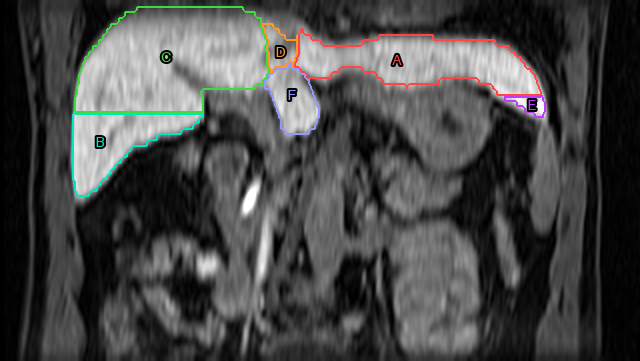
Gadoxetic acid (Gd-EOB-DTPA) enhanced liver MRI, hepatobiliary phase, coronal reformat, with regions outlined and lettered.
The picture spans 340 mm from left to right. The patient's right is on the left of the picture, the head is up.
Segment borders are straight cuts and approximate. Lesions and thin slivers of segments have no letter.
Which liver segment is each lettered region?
A: segment II
B: segment V
C: segment VIII
D: segment IV
E: segment III
F: segment I